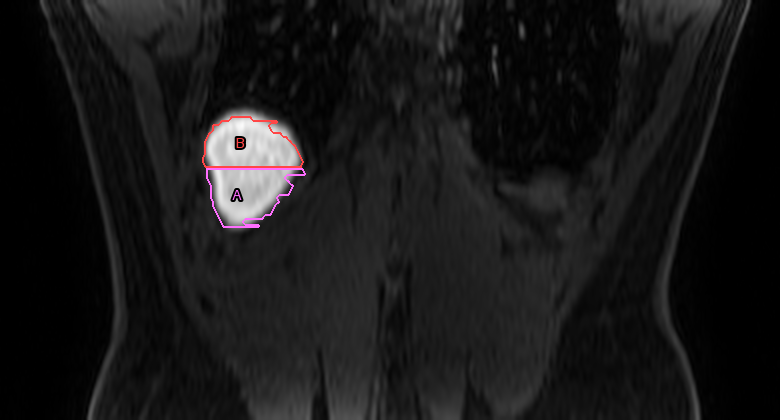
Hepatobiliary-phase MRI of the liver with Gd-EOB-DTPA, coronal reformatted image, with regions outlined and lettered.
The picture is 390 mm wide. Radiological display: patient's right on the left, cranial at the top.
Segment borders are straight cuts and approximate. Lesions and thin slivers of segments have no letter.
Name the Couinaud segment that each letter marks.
A: segment VI (right posterior section, inferior)
B: segment VII (right posterior section, superior)